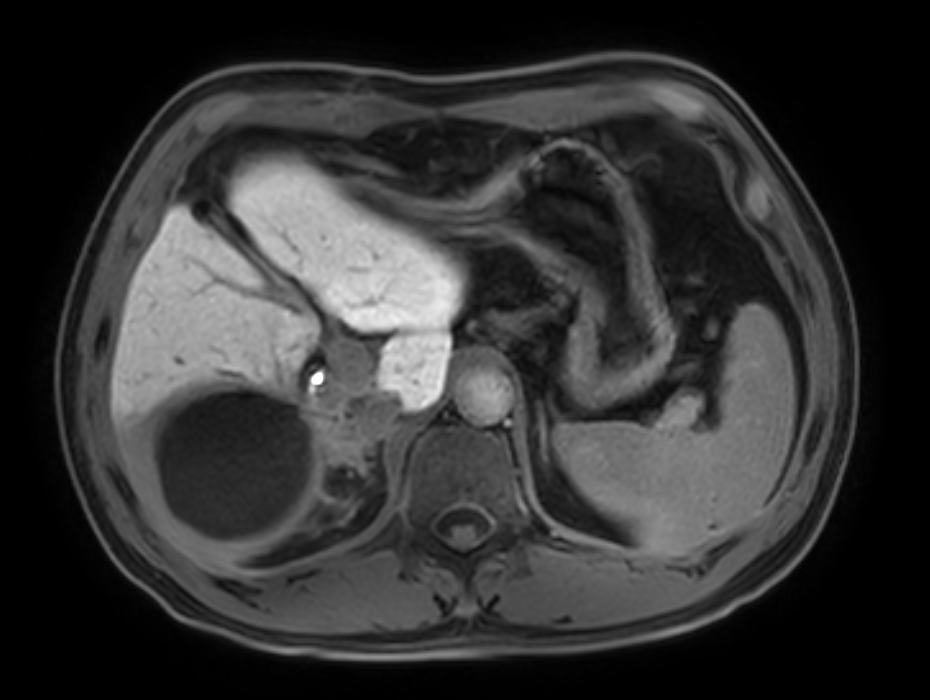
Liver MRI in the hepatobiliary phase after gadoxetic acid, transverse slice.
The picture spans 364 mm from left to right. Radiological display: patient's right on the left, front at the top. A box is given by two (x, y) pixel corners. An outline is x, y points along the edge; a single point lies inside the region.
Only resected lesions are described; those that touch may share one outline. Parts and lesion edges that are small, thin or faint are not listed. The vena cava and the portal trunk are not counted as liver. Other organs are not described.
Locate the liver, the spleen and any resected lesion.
The liver occupies box (112, 206)-(324, 557) and outline (263, 158) (306, 161) (385, 227) (432, 244) (463, 270) (465, 311) (444, 329) (453, 343) (449, 374) (428, 409) (405, 409) (393, 389) (377, 382) (381, 349) (401, 334) (364, 336) (345, 326) (318, 306) (293, 274) (264, 255) (231, 212) (227, 189) (236, 170). The spleen is seen at outline (752, 304) (770, 311) (791, 356) (794, 417) (784, 454) (766, 497) (743, 520) (692, 543) (656, 547) (642, 524) (600, 508) (573, 485) (553, 436) (562, 427) (586, 424) (712, 432) (721, 423) (728, 392) (728, 335). Focal liver lesion: (155, 385)-(317, 544), measuring 65 mm on this slice, darker than the surrounding parenchyma.